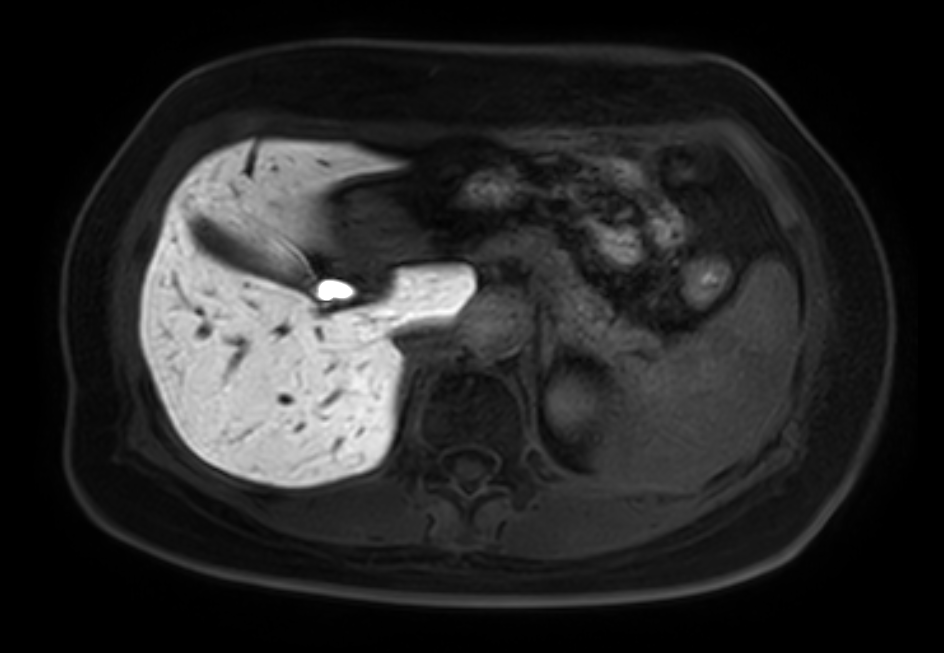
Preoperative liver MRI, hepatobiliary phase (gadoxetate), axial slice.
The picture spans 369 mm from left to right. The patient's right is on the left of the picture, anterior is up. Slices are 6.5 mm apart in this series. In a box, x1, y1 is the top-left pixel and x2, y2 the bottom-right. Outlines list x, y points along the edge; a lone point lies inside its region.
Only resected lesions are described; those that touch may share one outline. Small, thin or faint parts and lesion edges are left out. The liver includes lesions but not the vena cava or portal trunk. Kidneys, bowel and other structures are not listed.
On this slice:
- Liver: outline 269,141 344,144 389,166 323,190 314,246 291,234 248,237 192,212 187,234 206,258 301,293 321,318 384,302 402,266 463,264 477,279 460,310 387,337 399,354 387,447 348,479 284,484 204,455 140,339 148,270 178,189 240,145 252,176
- Spleen: outline 761,260 770,261 790,279 792,323 783,371 752,437 709,472 691,475 674,487 637,487 628,479 602,473 595,459 613,418 629,409 629,399 660,360 698,341 730,309
- Right paraspinal muscle group (erector spinae): outline 387,480 397,485 414,509 420,507 423,492 446,497 456,509 455,526 432,537 431,517 422,535 411,540 317,534 289,526 266,504
- Left paraspinal muscle group (erector spinae): outline 551,491 583,499 693,500 694,505 637,535 566,555 508,554 501,543 502,521 487,539 473,523 474,514 491,502 509,499 512,509 521,513 535,497